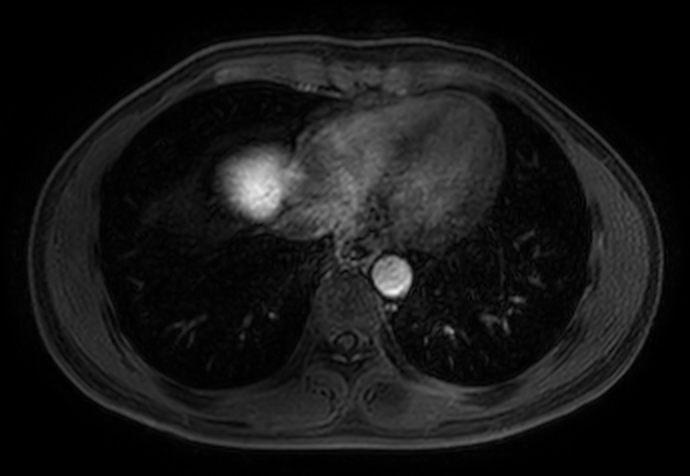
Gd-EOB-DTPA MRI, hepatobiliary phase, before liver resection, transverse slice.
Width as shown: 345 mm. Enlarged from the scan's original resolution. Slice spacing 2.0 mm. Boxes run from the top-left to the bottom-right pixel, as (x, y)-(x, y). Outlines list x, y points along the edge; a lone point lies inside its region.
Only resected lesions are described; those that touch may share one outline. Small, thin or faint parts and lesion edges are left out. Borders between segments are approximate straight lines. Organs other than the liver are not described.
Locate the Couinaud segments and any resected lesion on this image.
Segment IV: outline (252, 154) (269, 154) (273, 156) (281, 166) (281, 169) (285, 172) (285, 183) (277, 195) (242, 163) (244, 158). Segment VIII is seen at outline (236, 162) (241, 162) (277, 196) (275, 205) (267, 213) (254, 213) (240, 207) (232, 199) (226, 183) (226, 170).
This slice passes through no resected lesion.